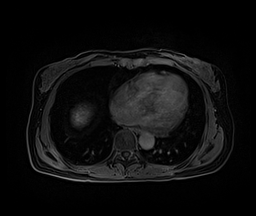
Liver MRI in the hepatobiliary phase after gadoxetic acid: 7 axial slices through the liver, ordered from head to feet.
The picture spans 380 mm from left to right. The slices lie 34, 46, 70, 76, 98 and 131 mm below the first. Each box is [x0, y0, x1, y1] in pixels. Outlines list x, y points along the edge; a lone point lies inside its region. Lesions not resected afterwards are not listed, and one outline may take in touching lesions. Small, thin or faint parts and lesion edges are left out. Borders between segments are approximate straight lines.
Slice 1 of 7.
Cuts segment VIII.
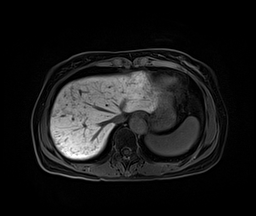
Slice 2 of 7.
Cuts segments II, IV, VII and VIII.
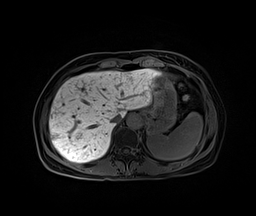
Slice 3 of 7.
Cuts segments I, II, IV, VII and VIII.
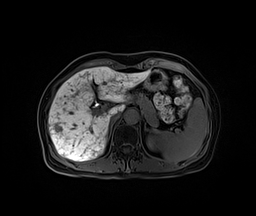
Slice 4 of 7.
Cuts segments I, III, IV, V and VI. Focal liver lesion at [54, 123, 62, 132], located in segment V, 16 mm across on this slice, darker than the surrounding parenchyma.
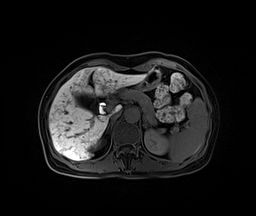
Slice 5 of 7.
Cuts segments III, IV, V and VI.
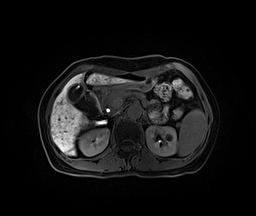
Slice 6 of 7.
Cuts segments III, IV, V and VI.
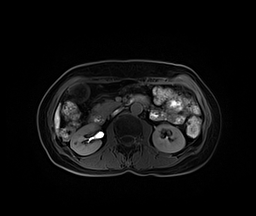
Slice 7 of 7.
Cuts the liver.
Summary: focal liver lesion in segment V, up to 16 mm across; later resected. Histology of the resected specimen: acute liver injury. Non-tumoral liver on pathology: hepatitis.